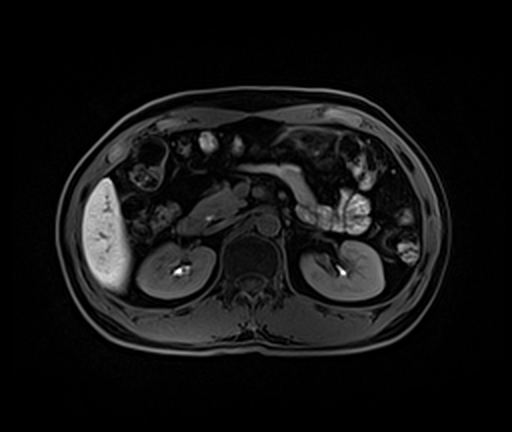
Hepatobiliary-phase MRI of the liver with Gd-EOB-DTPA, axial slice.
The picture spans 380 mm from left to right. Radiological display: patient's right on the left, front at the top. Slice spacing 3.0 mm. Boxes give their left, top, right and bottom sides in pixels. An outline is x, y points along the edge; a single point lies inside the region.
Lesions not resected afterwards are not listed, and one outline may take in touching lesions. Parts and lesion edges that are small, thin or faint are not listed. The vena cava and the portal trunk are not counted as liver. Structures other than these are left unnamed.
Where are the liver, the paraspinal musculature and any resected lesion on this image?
The liver is seen at outline (104, 178) (109, 178) (115, 192) (115, 201) (123, 226) (123, 241) (129, 254) (127, 281) (117, 291) (108, 291) (84, 259) (82, 208) (92, 195) (96, 184). The right paraspinal musculature lies at outline (210, 296) (217, 296) (224, 310) (227, 310) (230, 304) (245, 306) (247, 315) (237, 333) (227, 337) (162, 337) (152, 335) (136, 325) (136, 320) (161, 320) (183, 316). The left paraspinal musculature occupies outline (284, 298) (299, 298) (313, 306) (314, 310) (321, 310) (338, 318) (371, 318) (371, 323) (363, 333) (345, 341) (298, 341) (270, 335) (266, 333) (264, 326) (258, 325) (254, 319) (254, 310) (262, 304) (279, 308).
No lesion that was later resected is cut by this slice.